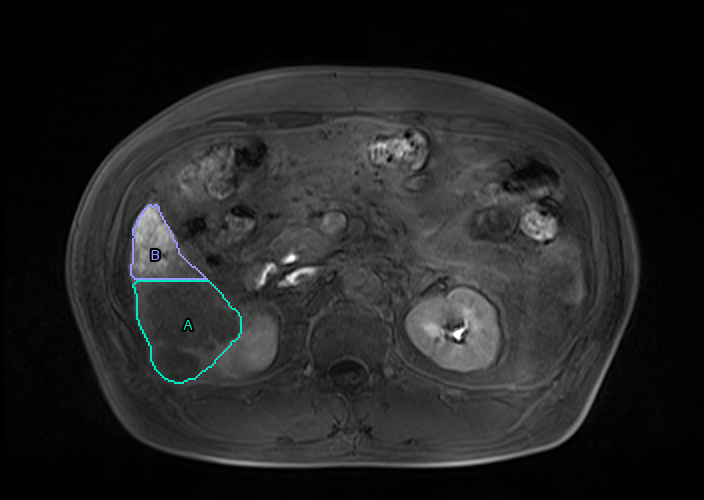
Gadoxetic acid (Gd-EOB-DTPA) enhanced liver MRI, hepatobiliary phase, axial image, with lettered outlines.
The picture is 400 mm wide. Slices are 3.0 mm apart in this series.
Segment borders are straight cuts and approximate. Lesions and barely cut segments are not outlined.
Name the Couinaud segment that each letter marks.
A: segment VI (right posterior section, inferior)
B: segment V (right anterior section, inferior)